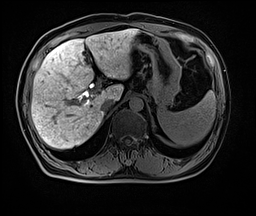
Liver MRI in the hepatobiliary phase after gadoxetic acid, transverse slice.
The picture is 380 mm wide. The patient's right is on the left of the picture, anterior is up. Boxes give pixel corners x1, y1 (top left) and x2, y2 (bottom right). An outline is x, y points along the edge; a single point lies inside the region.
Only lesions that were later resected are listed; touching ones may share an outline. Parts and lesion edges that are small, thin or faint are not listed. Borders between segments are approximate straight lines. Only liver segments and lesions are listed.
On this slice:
- Couinaud segment I: outline 114,84 121,84 123,87 120,97 117,100 108,99 101,102 97,97 98,95 107,87
- Couinaud segment III: outline 126,29 136,29 136,32 132,37 129,44 129,73 125,78 121,79 107,75 98,66 92,52 86,44 85,40 86,38 92,35 106,32 121,31
- Couinaud segment IV: outline 73,39 84,40 82,51 83,60 85,64 92,70 93,73 92,79 84,88 69,82 62,77 48,71 41,66 46,56 52,50 61,44
- Couinaud segment V: outline 41,67 82,89 70,100 72,105 80,107 97,98 101,103 99,108 34,121 32,116 33,86 35,76
- Couinaud segment VI: outline 96,109 99,109 102,112 102,116 95,130 84,141 70,147 61,148 49,144 41,136 35,124 35,122 45,121 62,116 80,114
No resected lesion lies on this slice.